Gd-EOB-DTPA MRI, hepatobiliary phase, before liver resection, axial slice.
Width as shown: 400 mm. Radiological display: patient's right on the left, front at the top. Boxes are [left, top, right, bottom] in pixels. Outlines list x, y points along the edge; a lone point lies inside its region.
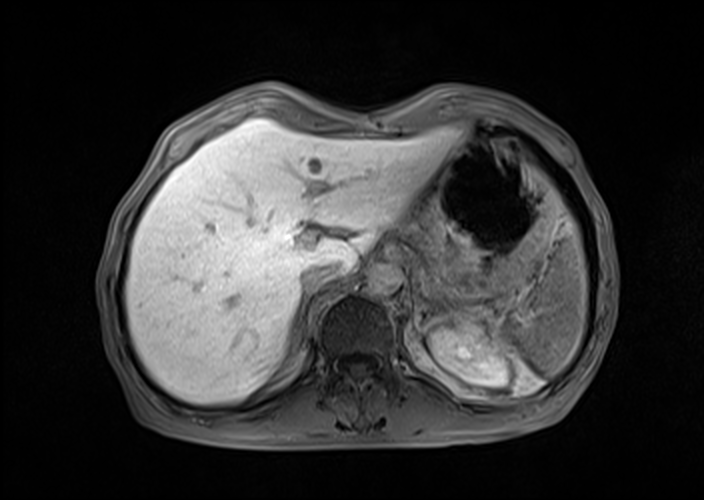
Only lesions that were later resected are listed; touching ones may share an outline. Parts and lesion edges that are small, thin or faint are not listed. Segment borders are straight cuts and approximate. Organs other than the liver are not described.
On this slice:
- Segment I (caudate lobe): outline 362,232 379,232 379,239 375,240 369,253 357,256 357,271 340,273 339,263 312,265 304,269 314,242 319,242 320,238 337,238 347,242 348,238 355,238
- Segment III (left lateral section, inferior): outline 446,124 461,124 465,133 451,146 443,165 409,198 405,211 391,225 379,231 356,231 337,225 320,227 318,138 407,140
- Segment IV (left medial section): outline 252,118 269,118 276,124 317,138 319,227 315,228 315,241 303,269 190,155 212,138
- Segment VII (right posterior section, superior): outline 294,284 301,284 303,299 293,312 283,357 273,375 247,399 237,403 192,405 174,397 148,377 126,327 132,322
- Segment VIII (right anterior section, superior): outline 188,152 301,268 295,280 297,283 126,323 124,276 136,220 162,178
No resected lesion lies on this slice.